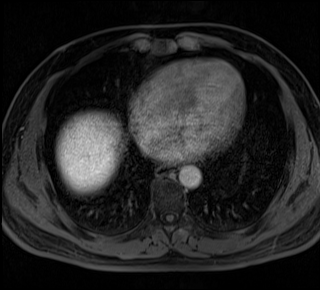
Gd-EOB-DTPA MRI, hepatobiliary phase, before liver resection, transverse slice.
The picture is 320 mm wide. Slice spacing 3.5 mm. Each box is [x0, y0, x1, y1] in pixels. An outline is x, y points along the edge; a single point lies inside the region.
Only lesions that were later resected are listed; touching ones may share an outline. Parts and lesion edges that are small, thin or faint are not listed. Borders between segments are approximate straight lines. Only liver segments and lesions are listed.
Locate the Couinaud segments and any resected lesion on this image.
S4 is seen at outline 94,114 101,115 109,120 114,125 114,127 116,130 116,134 115,135 113,134 91,117 87,115. S7: outline 108,172 111,172 105,181 97,187 90,190 79,190 74,188 70,184 74,182 84,180. S8 is seen at outline 86,115 115,136 114,165 111,171 69,183 59,163 58,146 64,129 76,118.